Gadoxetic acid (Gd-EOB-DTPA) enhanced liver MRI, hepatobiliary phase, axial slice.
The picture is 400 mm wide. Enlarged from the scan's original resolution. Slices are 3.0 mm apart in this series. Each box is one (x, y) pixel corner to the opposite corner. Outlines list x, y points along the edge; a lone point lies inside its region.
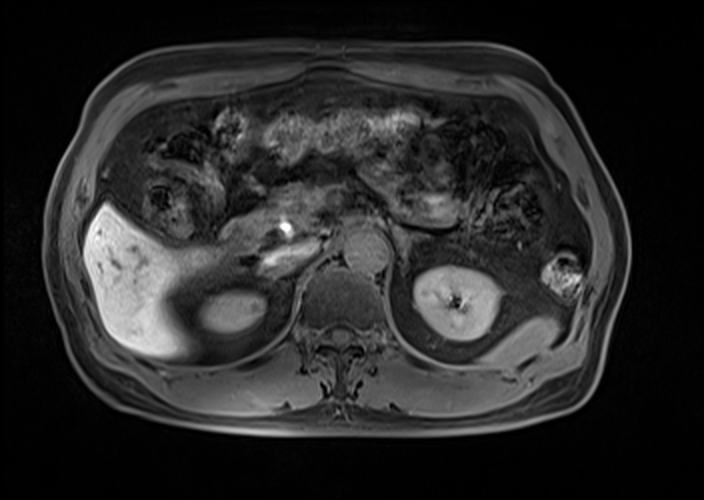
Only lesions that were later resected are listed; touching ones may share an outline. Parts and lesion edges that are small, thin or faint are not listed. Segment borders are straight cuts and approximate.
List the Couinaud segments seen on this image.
S5 and S6.
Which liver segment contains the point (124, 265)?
S5.
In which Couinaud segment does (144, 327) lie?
S6.